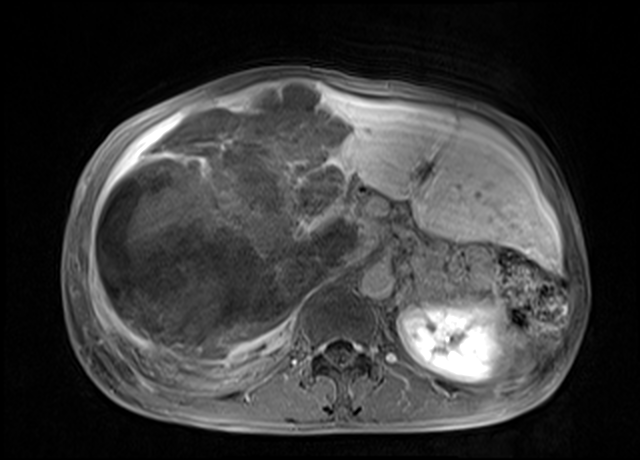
Preoperative liver MRI, hepatobiliary phase (gadoxetate), transverse slice.
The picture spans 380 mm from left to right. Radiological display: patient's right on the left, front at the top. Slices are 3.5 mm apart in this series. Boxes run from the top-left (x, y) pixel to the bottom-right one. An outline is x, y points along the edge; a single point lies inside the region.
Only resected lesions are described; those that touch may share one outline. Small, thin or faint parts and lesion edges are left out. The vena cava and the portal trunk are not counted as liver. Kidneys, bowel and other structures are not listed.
{"liver": "(90, 82) to (561, 365)", "spleen": "outline 544,332 555,332 559,338 559,343 545,357 542,357 521,379 506,379 504,376 510,371 514,361 514,348 519,348 520,350 527,348", "lesion": "(94, 82) to (395, 363); measuring 183 mm on this slice; hypointense to the surrounding liver"}